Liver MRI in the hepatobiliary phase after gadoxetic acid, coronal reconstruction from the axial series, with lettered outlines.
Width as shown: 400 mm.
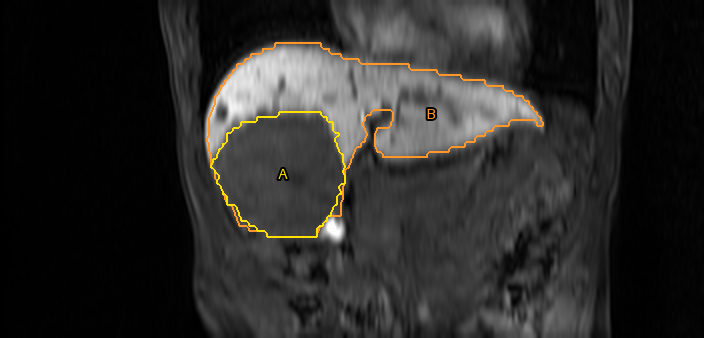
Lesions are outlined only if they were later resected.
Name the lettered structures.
A: liver lesion (later resected)
B: liver